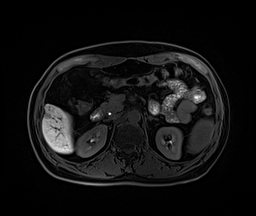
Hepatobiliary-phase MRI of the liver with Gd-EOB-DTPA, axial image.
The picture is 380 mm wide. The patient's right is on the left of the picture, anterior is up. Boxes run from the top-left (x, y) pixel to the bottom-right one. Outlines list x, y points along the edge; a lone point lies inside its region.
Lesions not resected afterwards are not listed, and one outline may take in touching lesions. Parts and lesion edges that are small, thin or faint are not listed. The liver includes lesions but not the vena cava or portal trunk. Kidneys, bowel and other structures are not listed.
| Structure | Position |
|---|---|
| liver | outline 47,104 59,108 69,118 70,139 72,146 72,150 70,152 59,152 53,149 44,136 43,119 45,106 |
| spleen | outline 207,119 210,119 212,121 213,130 204,146 197,151 193,151 190,147 190,145 195,127 200,121 |
| right paraspinal muscle group (erector spinae) | outline 112,155 116,158 121,158 122,160 124,160 124,166 120,168 121,171 119,174 93,174 85,172 79,168 84,165 91,166 96,161 102,160 104,158 |
| left paraspinal muscle group (erector spinae) | outline 147,157 153,157 159,160 164,164 164,167 167,166 169,168 180,166 180,168 165,176 157,176 153,172 138,174 133,164 140,159 142,159 140,163 143,164 |
| hepatic lesion | outline 45,114 48,114 49,115 49,117 48,118 45,118 44,117 44,115; 9 mm across on this slice; hypointense to the surrounding liver |